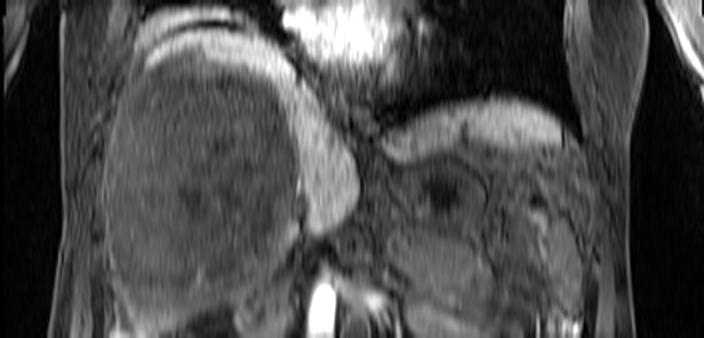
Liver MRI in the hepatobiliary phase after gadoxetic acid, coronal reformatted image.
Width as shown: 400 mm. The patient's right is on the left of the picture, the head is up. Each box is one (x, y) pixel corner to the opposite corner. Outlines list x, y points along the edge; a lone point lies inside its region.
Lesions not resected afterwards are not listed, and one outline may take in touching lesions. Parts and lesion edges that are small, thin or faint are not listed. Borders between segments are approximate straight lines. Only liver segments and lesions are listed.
Segment I (caudate lobe) is seen at outline 333,137 338,137 349,149 359,194 338,226 333,226 330,231 309,231 306,217 310,215 310,202 304,188 304,170 320,167 320,154. Segment II (left lateral section, superior) occupies outline 467,100 536,100 561,128 561,146 437,147 419,157 392,157 386,151 384,143 398,137 405,127 420,127 441,111 460,111. Segment V (right anterior section, inferior) is seen at outline 110,180 301,180 291,209 305,215 285,262 267,270 272,284 241,289 238,300 185,316 159,337 108,337 126,310 116,304 120,286 106,262 102,207. Segment VIII (right anterior section, superior) is seen at outline 193,26 224,26 227,32 252,32 275,43 327,122 318,168 305,168 304,179 108,178 120,91 132,88 128,80 144,67 144,54 155,42. The hepatic lesion is seen at box (104, 48) to (301, 337), located in segments V and VIII, longest diameter 175 mm here, darker than the surrounding parenchyma.